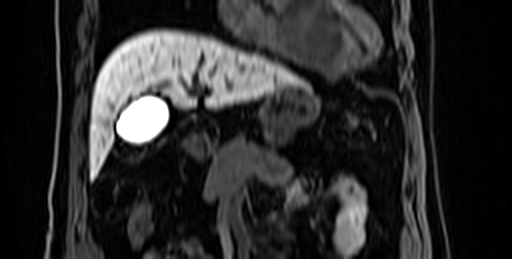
Liver MRI in the hepatobiliary phase after gadoxetic acid, coronal reconstruction from the axial series.
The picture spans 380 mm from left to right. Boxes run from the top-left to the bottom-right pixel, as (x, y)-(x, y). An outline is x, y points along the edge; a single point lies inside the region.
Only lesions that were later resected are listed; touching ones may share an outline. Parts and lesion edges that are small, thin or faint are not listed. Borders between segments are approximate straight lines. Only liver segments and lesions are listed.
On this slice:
- Segment II (left lateral section, superior): (206, 40)-(309, 88)
- Segment III (left lateral section, inferior): (206, 89)-(277, 108)
- Segment IV (left medial section): (140, 28)-(211, 108)
- Segment V (right anterior section, inferior): (90, 105)-(117, 177)
- Segment VIII (right anterior section, superior): (92, 36)-(145, 105)